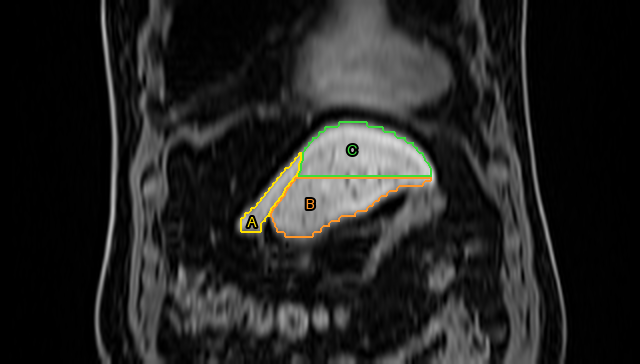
Hepatobiliary-phase MRI of the liver with Gd-EOB-DTPA, coronal reformatted image, with regions outlined and lettered.
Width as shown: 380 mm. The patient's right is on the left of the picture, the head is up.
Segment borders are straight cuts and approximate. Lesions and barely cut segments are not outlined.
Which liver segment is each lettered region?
A: segment IV
B: segment III
C: segment II